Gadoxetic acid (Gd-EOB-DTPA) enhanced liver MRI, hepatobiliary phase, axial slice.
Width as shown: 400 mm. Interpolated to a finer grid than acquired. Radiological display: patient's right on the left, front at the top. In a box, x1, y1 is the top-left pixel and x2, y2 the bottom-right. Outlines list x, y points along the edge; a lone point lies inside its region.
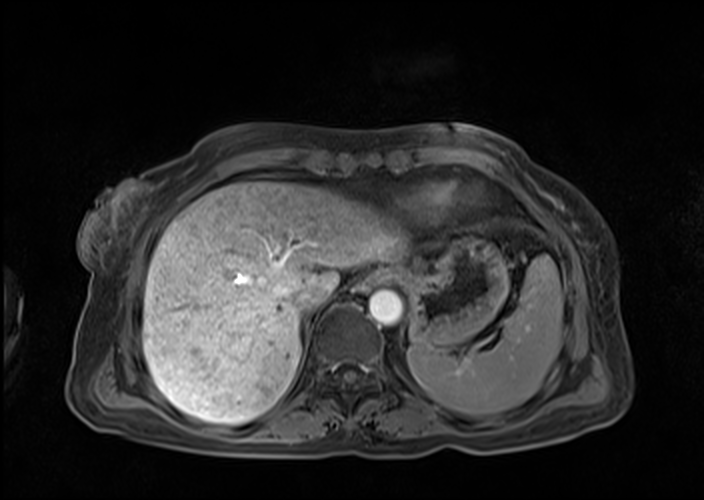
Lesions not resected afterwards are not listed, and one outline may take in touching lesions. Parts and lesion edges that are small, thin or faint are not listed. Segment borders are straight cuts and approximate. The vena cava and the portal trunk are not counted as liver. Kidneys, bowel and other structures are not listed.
The liver is seen at outline 234,184 323,192 369,220 391,245 377,257 347,269 309,266 312,272 339,274 339,285 326,291 321,285 304,283 295,294 293,301 301,308 299,359 287,389 253,419 226,425 176,409 156,387 140,349 140,310 144,309 144,282 152,252 170,222 196,198. The spleen lies at outline 540,258 549,260 557,272 561,335 537,387 513,405 488,409 487,413 470,413 434,397 410,371 408,350 431,348 456,360 495,350 522,307 528,268.
This slice passes through no resected lesion.